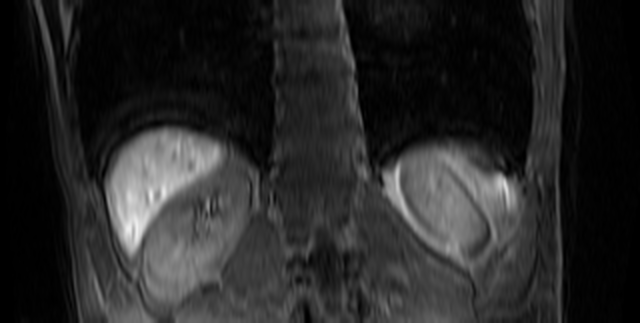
Hepatobiliary-phase MRI of the liver with Gd-EOB-DTPA, coronal reformat.
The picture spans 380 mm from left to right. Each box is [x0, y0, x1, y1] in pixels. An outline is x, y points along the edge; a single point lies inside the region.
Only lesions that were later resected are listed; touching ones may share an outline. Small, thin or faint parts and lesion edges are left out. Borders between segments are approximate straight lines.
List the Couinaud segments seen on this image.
Couinaud segments VI and VII.
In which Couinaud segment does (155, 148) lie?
Couinaud segment VII.